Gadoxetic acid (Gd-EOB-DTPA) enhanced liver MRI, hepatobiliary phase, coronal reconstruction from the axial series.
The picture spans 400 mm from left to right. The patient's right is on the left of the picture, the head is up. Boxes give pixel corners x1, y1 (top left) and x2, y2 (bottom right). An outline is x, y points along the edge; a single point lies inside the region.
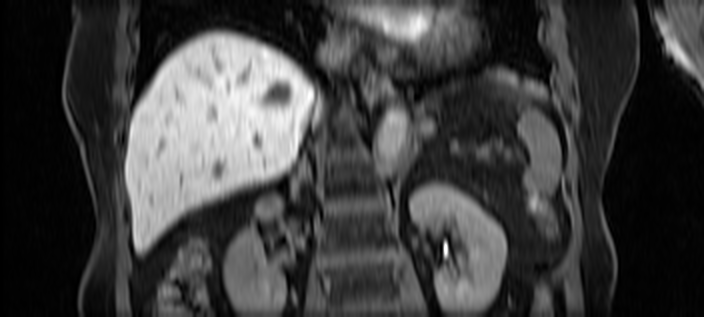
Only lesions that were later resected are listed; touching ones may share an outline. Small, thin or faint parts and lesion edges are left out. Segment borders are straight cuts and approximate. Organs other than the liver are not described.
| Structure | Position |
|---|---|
| segment V | outline 131,126 279,127 279,173 272,179 239,184 236,189 227,189 225,194 215,194 212,200 191,205 139,253 132,236 132,202 124,172 |
| segment VI | outline 280,127 299,127 299,141 291,162 280,173 |
| segment VII | outline 280,53 293,64 309,91 300,126 280,126 |
| segment VIII | outline 207,32 232,32 235,37 260,42 263,48 279,53 279,126 133,126 136,107 162,64 185,42 204,37 |
This slice passes through no resected lesion.